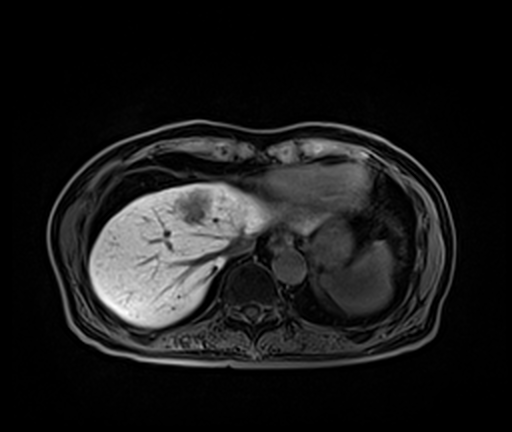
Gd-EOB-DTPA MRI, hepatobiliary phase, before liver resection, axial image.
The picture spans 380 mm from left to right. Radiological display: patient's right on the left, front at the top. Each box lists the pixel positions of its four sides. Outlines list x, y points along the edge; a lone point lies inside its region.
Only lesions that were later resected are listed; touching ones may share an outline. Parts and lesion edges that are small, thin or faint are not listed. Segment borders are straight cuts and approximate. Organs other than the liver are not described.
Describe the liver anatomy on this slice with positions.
S2: left=228, top=186, right=273, bottom=237. S4: outline (188, 184) (225, 184) (227, 186) (229, 221) (231, 222) (231, 237) (229, 239) (210, 227) (205, 221) (178, 207) (160, 193) (168, 188) (177, 188). S7 lies at left=90, top=254, right=223, bottom=327. S8: outline (156, 192) (227, 238) (225, 247) (217, 253) (92, 253) (100, 232) (110, 218) (134, 200). The lesion is seen at left=172, top=188, right=211, bottom=225, located in S4, extending into S8, longest diameter 33 mm here, darker than the surrounding parenchyma.